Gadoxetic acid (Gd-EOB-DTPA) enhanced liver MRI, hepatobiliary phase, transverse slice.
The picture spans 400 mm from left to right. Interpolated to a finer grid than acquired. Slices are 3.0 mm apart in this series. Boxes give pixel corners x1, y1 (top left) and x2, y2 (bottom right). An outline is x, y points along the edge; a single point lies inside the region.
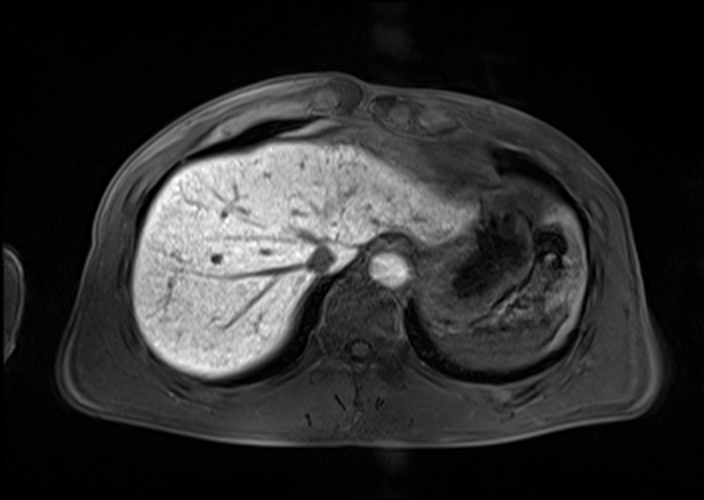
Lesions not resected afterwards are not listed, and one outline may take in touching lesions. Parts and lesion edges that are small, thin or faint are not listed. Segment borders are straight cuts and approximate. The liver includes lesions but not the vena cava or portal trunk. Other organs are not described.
On this slice:
- Liver: outline 270,142 359,146 438,196 475,208 475,217 445,245 424,245 401,231 382,231 358,245 357,255 337,273 326,273 334,258 316,243 301,268 313,281 279,347 257,365 229,375 194,375 162,359 136,323 132,258 140,228 156,192 188,162
- Spleen: outline 540,328 545,330 545,337 537,342 537,347 530,347 523,351 480,355 479,353 472,353 468,347 468,340 474,334 499,336 500,334 533,332